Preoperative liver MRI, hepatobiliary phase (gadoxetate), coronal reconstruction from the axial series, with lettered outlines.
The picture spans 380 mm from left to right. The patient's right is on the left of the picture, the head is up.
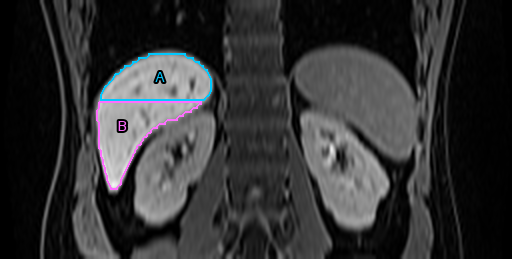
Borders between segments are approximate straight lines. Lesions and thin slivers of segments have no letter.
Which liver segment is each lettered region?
A: Couinaud segment VII
B: Couinaud segment VI